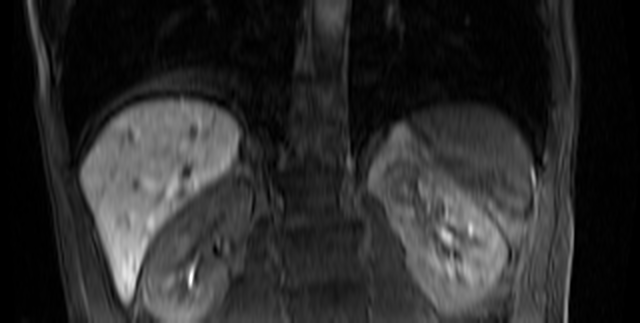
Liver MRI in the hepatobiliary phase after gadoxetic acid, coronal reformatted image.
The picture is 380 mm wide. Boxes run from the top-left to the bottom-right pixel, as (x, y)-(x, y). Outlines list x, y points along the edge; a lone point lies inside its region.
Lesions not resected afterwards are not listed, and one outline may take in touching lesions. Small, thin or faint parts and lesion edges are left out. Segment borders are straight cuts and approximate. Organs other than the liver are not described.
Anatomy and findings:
- Segment VI: outline (85, 166) (225, 167) (212, 181) (203, 181) (200, 186) (195, 186) (192, 196) (181, 196) (173, 210) (147, 238) (135, 273) (133, 291) (127, 301) (120, 296) (116, 286) (96, 213) (82, 185) (82, 167)
- Segment VII: outline (139, 101) (204, 101) (207, 106) (224, 111) (235, 122) (239, 132) (237, 150) (229, 165) (87, 166) (92, 147) (106, 127) (121, 111) (136, 106)
No lesion that was later resected is cut by this slice.